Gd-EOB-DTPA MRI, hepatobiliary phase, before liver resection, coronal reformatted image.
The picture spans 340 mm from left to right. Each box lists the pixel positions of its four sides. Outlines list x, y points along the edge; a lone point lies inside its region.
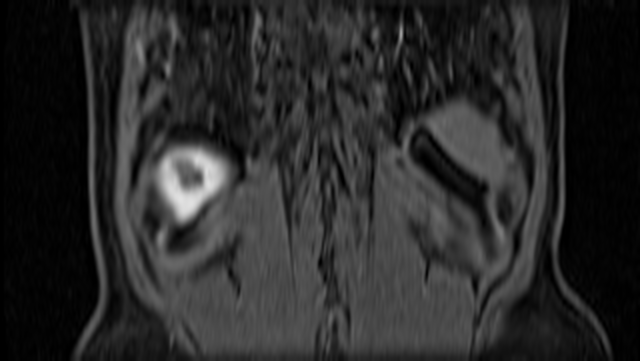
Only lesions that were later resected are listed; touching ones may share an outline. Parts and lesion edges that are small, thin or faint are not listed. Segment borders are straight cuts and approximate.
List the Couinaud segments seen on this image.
Segments 6 and 7.
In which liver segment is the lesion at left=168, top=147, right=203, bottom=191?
Segment 6, partly also segment 7.
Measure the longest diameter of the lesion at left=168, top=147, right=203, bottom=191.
About 26 mm.
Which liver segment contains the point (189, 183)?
Segment 6.
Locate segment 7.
Outline (179, 147) (196, 147) (199, 152) (214, 152) (215, 157) (168, 157) (169, 152) (176, 152).
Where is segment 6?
Outline (163, 158) (222, 158) (229, 165) (223, 190) (215, 191) (207, 207) (198, 213) (175, 213) (162, 196) (156, 195) (164, 184) (158, 179) (160, 170) (156, 167).